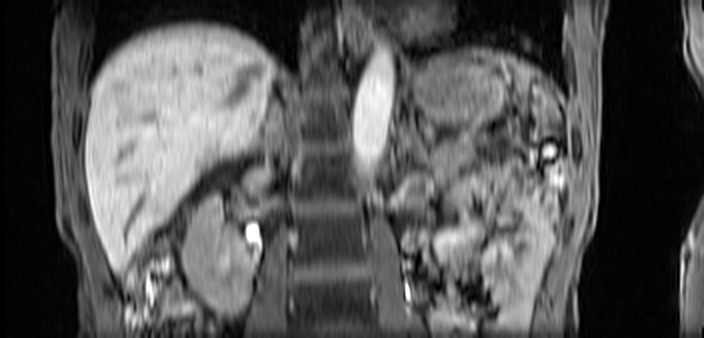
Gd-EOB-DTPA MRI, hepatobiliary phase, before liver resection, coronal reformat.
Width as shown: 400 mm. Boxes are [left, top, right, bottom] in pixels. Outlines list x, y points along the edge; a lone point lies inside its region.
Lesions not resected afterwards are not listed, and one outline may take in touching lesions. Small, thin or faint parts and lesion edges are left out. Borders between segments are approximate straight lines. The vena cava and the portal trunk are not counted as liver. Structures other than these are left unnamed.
Liver: outline 175,21 232,26 239,37 263,48 255,61 267,70 265,125 248,147 231,157 215,157 193,180 173,215 155,228 152,237 135,244 123,273 115,274 94,220 86,178 92,91 106,64 127,42 149,26 173,26.